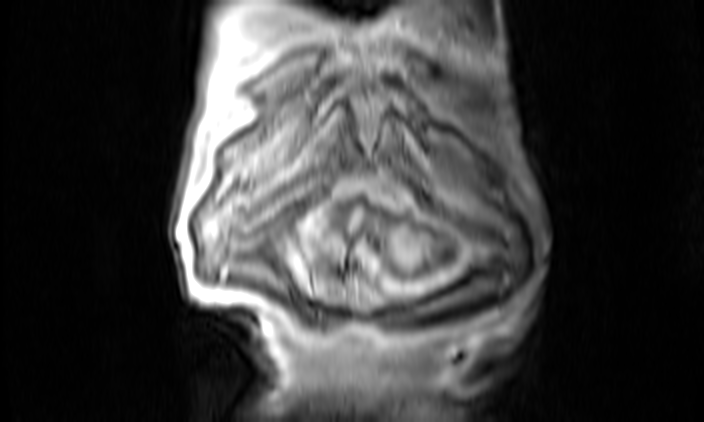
Gadoxetic acid (Gd-EOB-DTPA) enhanced liver MRI, hepatobiliary phase, coronal reformat.
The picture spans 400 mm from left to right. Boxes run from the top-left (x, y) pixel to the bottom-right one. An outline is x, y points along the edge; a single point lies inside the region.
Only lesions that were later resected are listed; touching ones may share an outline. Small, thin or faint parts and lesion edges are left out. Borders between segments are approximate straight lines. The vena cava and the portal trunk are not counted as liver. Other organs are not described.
The liver lies at (410, 248).